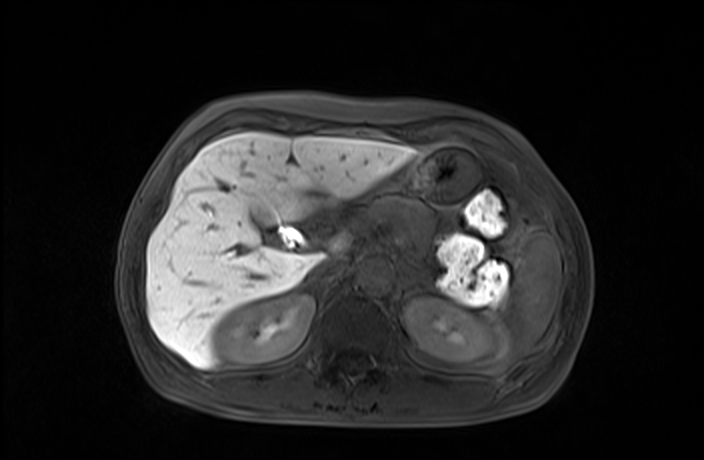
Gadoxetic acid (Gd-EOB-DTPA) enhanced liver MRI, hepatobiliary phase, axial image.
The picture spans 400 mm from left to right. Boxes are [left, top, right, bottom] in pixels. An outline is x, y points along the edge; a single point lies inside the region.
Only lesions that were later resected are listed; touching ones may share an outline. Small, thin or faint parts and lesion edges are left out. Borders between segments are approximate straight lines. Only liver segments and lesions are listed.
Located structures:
- S1: outline 338,234 345,234 351,240 351,247 343,255 326,257 323,263 316,265 313,269 308,269 306,267 306,260 311,258 314,254 321,252 322,246 330,238 333,238
- S3: outline 290,136 389,142 413,148 417,153 359,195 340,199 308,187 292,155
- S4: outline 230,134 289,136 291,153 287,161 297,164 307,184 309,213 305,217 284,225 204,153 208,146
- S5: outline 202,152 283,224 265,232 265,245 292,256 305,256 307,271 301,277 146,275 148,240 154,228 166,217 178,176
- S6: outline 148,278 301,279 289,289 246,301 222,317 213,334 215,359 221,367 200,369 166,347 152,329 146,313
No lesion that was later resected is cut by this slice.